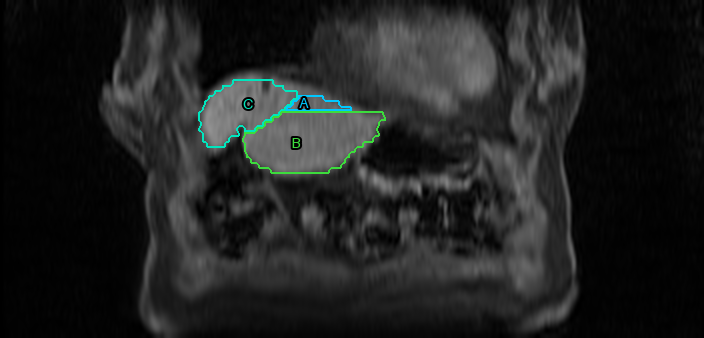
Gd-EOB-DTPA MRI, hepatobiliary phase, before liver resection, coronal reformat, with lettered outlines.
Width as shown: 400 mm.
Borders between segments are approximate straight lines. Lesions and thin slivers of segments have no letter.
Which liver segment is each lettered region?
A: segment 2
B: segment 3
C: segment 4